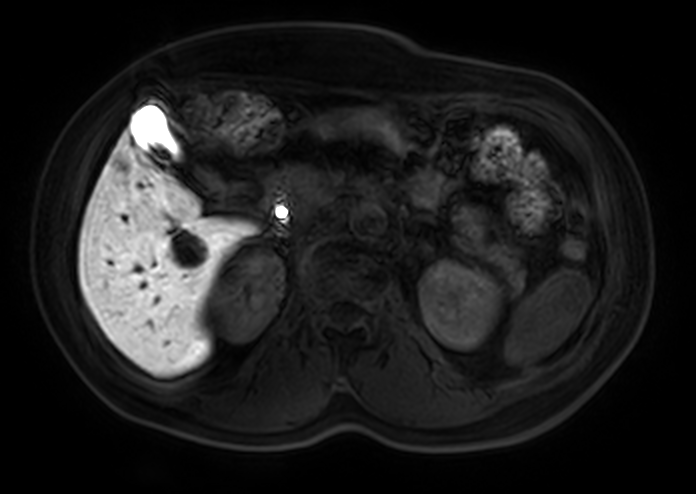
Preoperative liver MRI, hepatobiliary phase (gadoxetate), axial slice.
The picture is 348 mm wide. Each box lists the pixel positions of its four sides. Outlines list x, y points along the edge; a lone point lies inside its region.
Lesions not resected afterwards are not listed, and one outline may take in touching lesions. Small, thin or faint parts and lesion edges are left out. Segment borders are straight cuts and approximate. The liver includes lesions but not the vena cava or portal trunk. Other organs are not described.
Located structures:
- Liver: outline (128, 126) (133, 141) (152, 166) (195, 192) (201, 206) (200, 218) (245, 220) (263, 230) (242, 239) (213, 270) (211, 287) (205, 294) (205, 325) (211, 336) (209, 353) (195, 371) (181, 377) (154, 375) (126, 357) (86, 307) (80, 293) (84, 216) (104, 162)
- Spleen: outline (564, 272) (581, 272) (585, 278) (583, 313) (553, 349) (537, 359) (512, 365) (502, 355) (508, 320) (526, 300)
- Right paraspinal muscle group: outline (282, 342) (331, 350) (333, 371) (329, 374) (329, 403) (325, 409) (307, 423) (281, 431) (242, 431) (216, 425) (200, 404) (226, 388) (251, 388) (266, 358)
- Left paraspinal muscle group: outline (390, 336) (413, 342) (426, 360) (435, 362) (454, 382) (481, 390) (489, 398) (489, 405) (467, 421) (451, 423) (416, 423) (370, 405) (356, 391) (348, 364) (360, 348) (379, 348)
- Hepatic lesion: outline (118, 148) (131, 150) (137, 158) (135, 171) (127, 177) (114, 177) (106, 169) (108, 156); in segment 5; measuring 17 mm on this slice